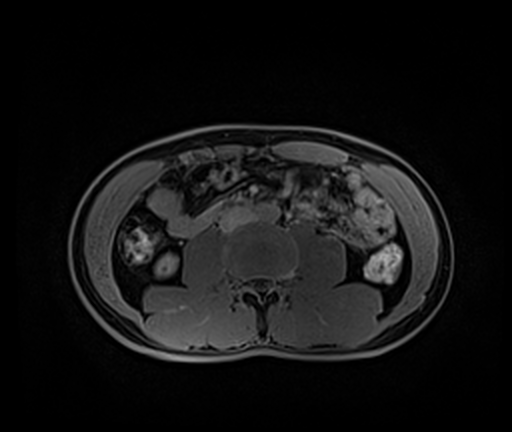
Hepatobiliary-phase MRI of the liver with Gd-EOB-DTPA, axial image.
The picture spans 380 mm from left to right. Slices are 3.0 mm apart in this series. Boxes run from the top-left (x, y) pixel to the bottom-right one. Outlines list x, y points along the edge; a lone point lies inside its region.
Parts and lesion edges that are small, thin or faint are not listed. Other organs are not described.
On this slice:
- Right paraspinal muscle group: outline 222,286 229,288 234,304 243,304 255,310 253,335 237,347 212,347 205,343 180,345 146,329 148,316 152,312 167,314 205,304
- Left paraspinal muscle group: outline 294,294 304,302 311,302 314,298 337,298 342,302 351,302 371,318 375,331 365,343 355,345 342,345 337,341 280,345 272,339 268,331 270,312 272,308 280,306 291,310